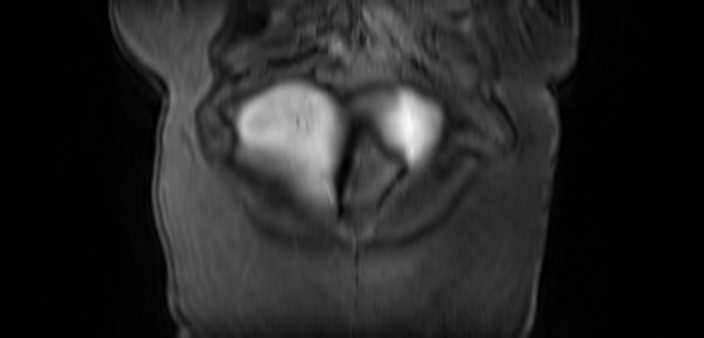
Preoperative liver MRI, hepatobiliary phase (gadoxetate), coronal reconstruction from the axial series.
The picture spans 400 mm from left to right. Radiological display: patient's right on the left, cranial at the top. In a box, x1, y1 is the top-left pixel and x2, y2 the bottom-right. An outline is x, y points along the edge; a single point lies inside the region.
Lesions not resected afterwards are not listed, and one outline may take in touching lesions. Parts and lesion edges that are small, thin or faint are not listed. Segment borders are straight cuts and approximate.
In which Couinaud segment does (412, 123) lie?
Segment II.
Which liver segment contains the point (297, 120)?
Segment IV.
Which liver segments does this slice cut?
Segments II, III and IV.